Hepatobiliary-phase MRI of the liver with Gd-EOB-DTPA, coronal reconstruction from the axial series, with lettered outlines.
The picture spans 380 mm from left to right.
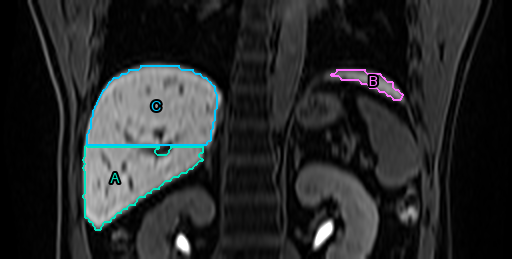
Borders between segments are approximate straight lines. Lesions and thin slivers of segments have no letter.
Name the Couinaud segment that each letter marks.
A: segment VI (right posterior section, inferior)
B: segment II (left lateral section, superior)
C: segment VII (right posterior section, superior)